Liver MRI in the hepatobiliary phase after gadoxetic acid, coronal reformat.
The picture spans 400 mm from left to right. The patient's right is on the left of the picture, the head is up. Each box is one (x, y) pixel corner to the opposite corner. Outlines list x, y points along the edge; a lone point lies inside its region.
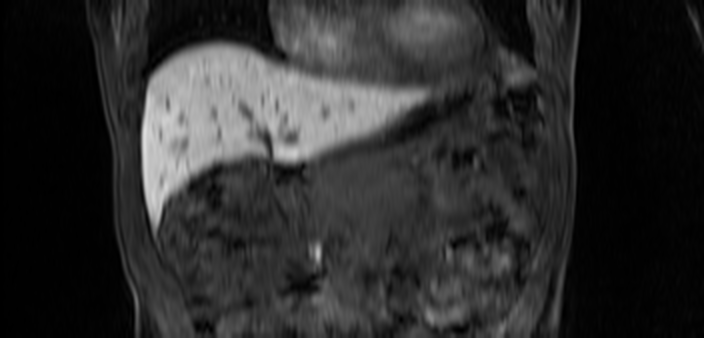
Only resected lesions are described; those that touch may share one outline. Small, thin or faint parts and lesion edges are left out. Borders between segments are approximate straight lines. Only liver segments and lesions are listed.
S2 lies at (331, 105). S3 lies at (298, 142). S4 lies at (229, 101). S5 lies at (164, 168). S8 lies at (156, 92).